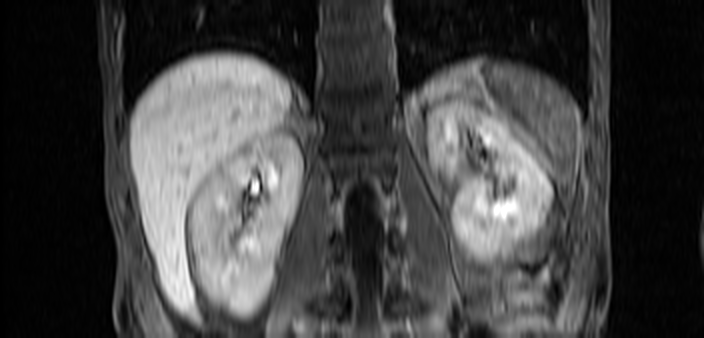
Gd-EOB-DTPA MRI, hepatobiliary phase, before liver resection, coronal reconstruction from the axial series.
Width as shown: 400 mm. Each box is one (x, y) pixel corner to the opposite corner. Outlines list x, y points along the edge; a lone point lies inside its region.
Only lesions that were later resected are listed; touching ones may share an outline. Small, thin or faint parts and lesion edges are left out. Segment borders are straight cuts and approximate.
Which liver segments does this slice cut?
Segments VI and VII.
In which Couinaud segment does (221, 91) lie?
Segment VII.